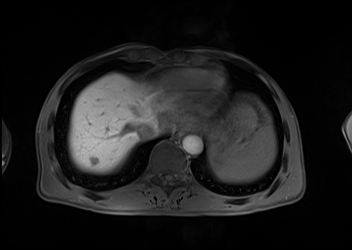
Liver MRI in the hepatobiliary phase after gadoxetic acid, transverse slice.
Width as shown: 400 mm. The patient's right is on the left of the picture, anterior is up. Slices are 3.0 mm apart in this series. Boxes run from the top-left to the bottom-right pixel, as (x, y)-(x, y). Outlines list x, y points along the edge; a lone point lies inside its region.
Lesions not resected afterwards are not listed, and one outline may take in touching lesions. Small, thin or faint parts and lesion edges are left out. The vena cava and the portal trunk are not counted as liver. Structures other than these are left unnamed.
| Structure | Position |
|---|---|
| liver | outline (111, 74) (121, 74) (143, 86) (166, 93) (198, 96) (204, 100) (207, 115) (195, 123) (174, 125) (167, 130) (159, 128) (156, 132) (153, 131) (148, 120) (131, 123) (130, 126) (137, 131) (139, 141) (134, 144) (123, 159) (114, 168) (107, 171) (85, 170) (76, 162) (70, 148) (72, 114) (79, 95) (93, 82) |
| spleen | outline (261, 131) (268, 131) (272, 138) (272, 153) (270, 154) (268, 165) (256, 176) (249, 178) (237, 178) (236, 180) (235, 178) (220, 176) (215, 168) (215, 162) (223, 160) (243, 148) |